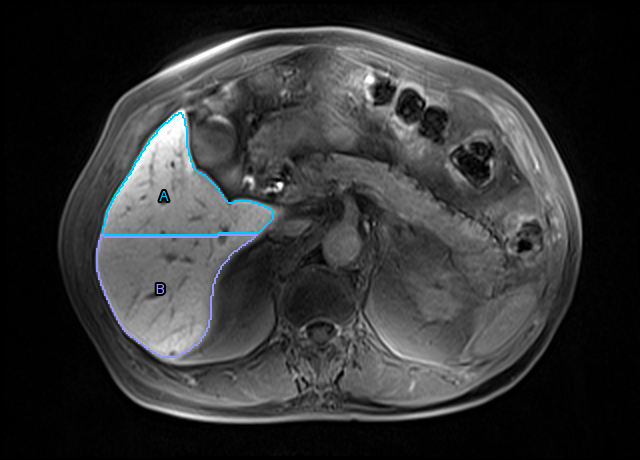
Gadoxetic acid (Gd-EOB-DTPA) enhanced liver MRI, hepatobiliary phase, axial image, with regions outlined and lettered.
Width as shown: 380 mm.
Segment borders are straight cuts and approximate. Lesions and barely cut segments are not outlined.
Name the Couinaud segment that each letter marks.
A: S5
B: S6